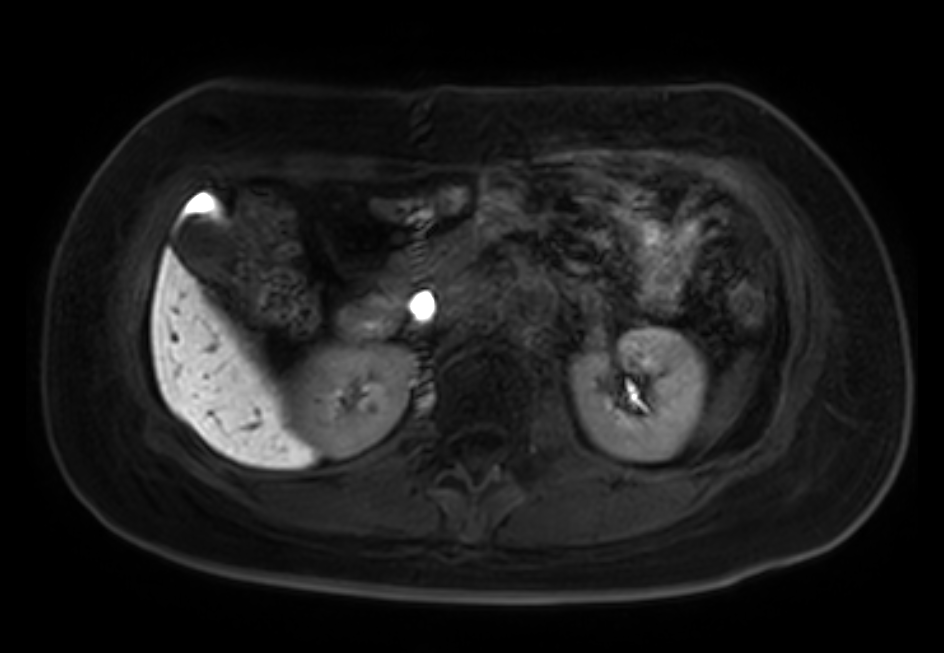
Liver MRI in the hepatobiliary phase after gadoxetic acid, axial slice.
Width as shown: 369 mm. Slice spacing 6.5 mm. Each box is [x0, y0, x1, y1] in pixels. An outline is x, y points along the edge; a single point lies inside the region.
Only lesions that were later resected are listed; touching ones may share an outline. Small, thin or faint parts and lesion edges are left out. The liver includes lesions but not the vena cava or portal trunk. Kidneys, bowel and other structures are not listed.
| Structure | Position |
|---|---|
| liver | outline 168,252 193,279 204,303 258,379 280,427 308,451 306,462 273,466 236,458 210,442 167,399 158,372 152,318 |
| spleen | outline 745,356 752,357 754,364 737,409 723,432 708,444 703,445 700,443 699,437 709,419 714,393 734,364 |
| right paraspinal muscle group | [256, 460, 465, 537] |
| left paraspinal muscle group | [484, 474, 698, 544] |